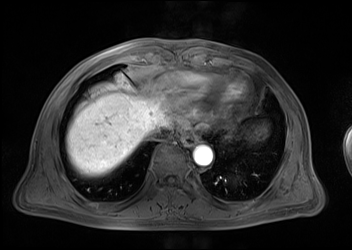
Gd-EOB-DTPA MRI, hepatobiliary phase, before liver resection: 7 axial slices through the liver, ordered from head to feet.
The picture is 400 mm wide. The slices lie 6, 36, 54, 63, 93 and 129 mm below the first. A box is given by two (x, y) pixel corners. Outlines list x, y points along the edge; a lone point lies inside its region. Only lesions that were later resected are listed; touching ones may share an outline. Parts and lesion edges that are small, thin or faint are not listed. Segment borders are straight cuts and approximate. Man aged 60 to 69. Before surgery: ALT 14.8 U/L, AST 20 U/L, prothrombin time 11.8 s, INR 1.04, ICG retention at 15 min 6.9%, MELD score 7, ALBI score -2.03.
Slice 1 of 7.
Seen here: segments IV, VII and VIII.
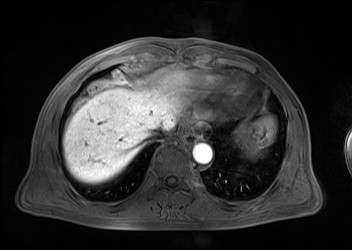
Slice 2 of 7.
Seen here: segments II, IV, VII and VIII.
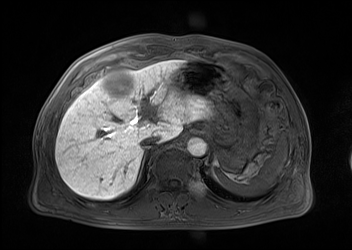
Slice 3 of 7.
Seen here: segments I, II, IV, VII and VIII. Hepatic lesion at (100, 71)-(136, 97), located in segment IV, 42 mm across on this slice, darker than the surrounding parenchyma.
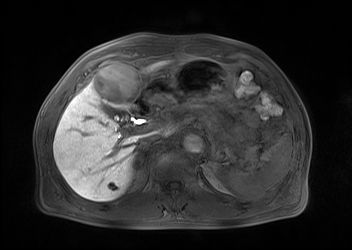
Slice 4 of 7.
Seen here: segments III, IV, V and VI. Hepatic lesion at (94, 63)-(141, 103), lying in segment IV, 56 mm across on this slice, hypointense to the surrounding liver.
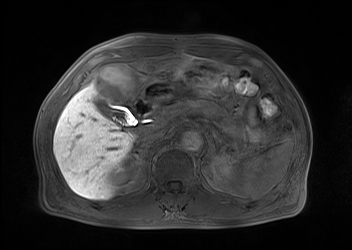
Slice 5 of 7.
Seen here: segments IV, V and VI. Hepatic lesion at (94, 64)-(139, 103), located in segment IV, longest diameter 53 mm here, hypointense relative to the liver.
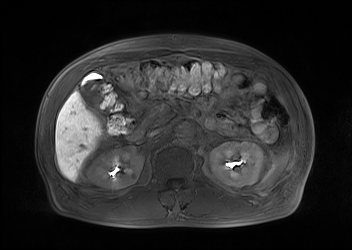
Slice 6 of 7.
Seen here: segments V and VI.
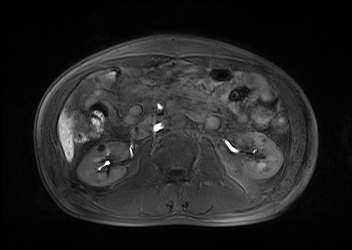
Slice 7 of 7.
Seen here: the liver.
Summary: hepatic lesion in segment IV, up to 57 mm across; later resected. Pathology result on record: hepatocellular carcinoma. Pathology of the surrounding liver: fibrosis or cirrhosis.
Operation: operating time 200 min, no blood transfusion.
No post-hepatectomy liver failure of grade B or C was recorded.